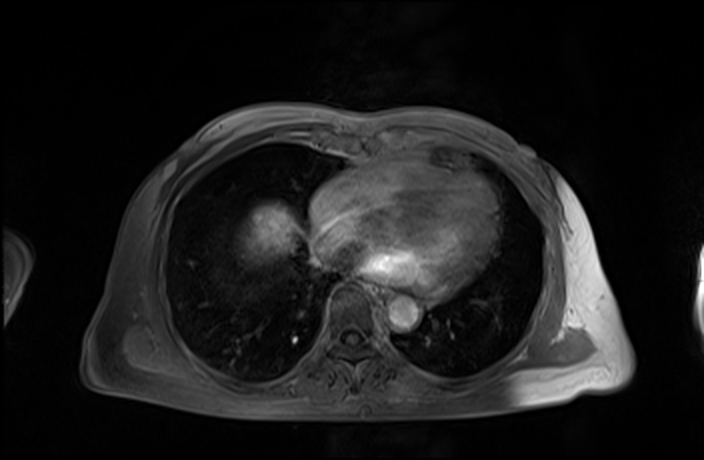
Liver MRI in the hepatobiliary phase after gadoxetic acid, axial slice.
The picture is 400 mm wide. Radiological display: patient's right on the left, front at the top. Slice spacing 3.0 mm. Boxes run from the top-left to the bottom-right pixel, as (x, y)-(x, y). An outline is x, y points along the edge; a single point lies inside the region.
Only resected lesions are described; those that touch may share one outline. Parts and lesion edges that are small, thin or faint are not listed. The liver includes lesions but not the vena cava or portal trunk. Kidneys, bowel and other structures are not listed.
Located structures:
- Liver: outline (272, 210) (285, 210) (289, 214) (291, 227) (287, 234) (287, 241) (277, 247) (256, 245) (254, 241) (256, 220)
This slice passes through no resected lesion.